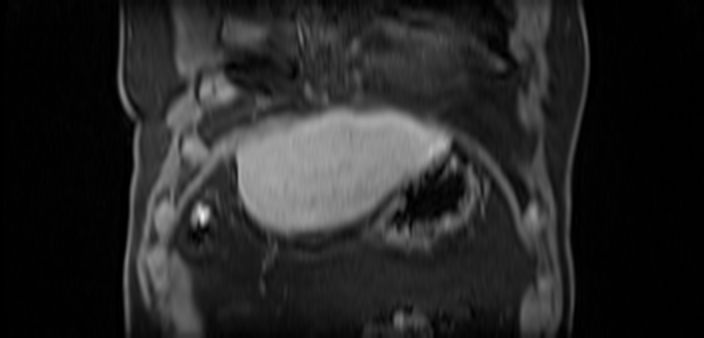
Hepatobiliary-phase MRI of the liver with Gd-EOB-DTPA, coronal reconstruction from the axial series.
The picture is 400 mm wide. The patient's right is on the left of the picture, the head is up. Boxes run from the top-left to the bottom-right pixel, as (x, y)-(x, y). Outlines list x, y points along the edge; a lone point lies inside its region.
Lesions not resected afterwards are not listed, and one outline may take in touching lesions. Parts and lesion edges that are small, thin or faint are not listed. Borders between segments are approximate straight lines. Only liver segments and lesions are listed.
{"segment 2": "outline (325, 111) (388, 111) (391, 116) (412, 116) (414, 121) (430, 121) (431, 125) (430, 126) (301, 126) (300, 125) (300, 122) (304, 120) (305, 116) (322, 116)", "segment 3": "outline (299, 126) (432, 126) (446, 132) (451, 141) (441, 157) (431, 157) (426, 168) (411, 173) (389, 194) (383, 194) (360, 221) (279, 231) (251, 216) (240, 194) (236, 167) (236, 154) (242, 151) (238, 146) (240, 128)"}
No lesion that was later resected is cut by this slice.